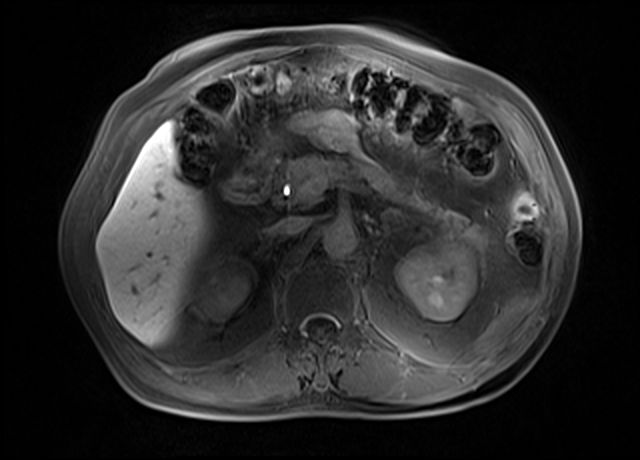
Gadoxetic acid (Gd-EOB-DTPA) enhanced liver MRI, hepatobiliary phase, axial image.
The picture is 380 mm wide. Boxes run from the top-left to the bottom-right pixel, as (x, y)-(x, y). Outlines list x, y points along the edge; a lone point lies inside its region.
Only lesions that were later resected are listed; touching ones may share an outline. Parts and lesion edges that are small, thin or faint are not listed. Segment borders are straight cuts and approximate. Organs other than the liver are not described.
Segment V is seen at outline (164, 124) (171, 126) (175, 177) (201, 202) (205, 214) (203, 235) (102, 233) (100, 230) (144, 144). Segment VI is seen at outline (100, 232) (110, 236) (201, 236) (201, 243) (187, 266) (173, 327) (163, 341) (153, 345) (140, 341) (116, 317) (96, 253).
No resected lesion lies on this slice.